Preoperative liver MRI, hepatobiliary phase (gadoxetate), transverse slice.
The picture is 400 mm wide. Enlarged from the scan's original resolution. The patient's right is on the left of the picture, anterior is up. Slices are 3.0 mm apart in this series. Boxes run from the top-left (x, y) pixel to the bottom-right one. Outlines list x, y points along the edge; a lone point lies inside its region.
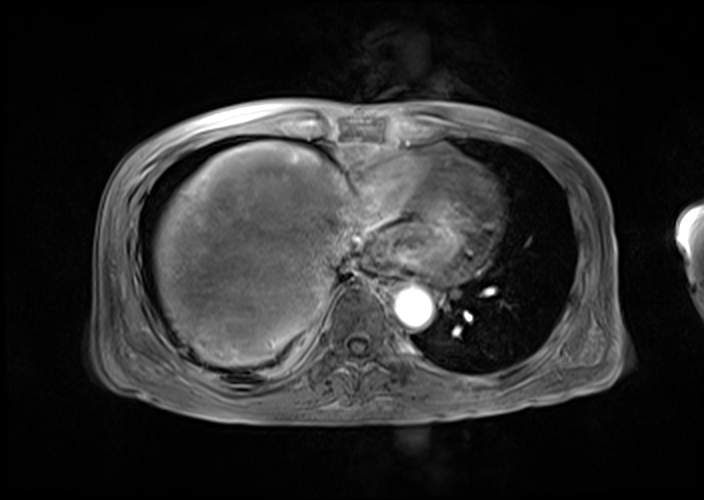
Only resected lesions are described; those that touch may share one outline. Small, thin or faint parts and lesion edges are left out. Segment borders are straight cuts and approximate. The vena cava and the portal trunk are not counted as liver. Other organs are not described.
Findings:
- Liver: (152, 142) to (347, 365)
- Lesion: (168, 148) to (339, 359); in segment 8, extending into segment 7; longest diameter 126 mm here